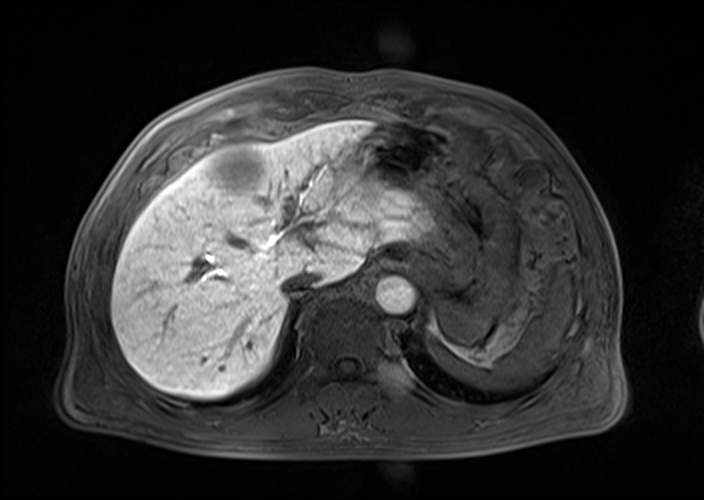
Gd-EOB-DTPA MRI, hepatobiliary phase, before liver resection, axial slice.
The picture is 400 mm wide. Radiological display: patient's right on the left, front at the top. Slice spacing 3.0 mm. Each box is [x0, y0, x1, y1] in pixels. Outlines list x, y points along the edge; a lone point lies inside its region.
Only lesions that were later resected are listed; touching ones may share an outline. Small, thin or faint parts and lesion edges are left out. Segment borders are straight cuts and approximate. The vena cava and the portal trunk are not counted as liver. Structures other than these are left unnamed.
{"liver": "outline 344,120 367,124 349,154 359,177 409,194 427,212 429,229 419,237 394,239 366,249 361,265 337,281 324,283 311,271 284,279 279,291 287,298 287,305 271,355 253,379 233,391 196,397 150,383 124,355 112,323 114,274 136,220 162,190 220,150 275,144", "spleen": "outline 558,282 565,282 569,292 567,321 561,326 559,339 525,377 504,379 498,373 498,362 518,349 528,326 550,307 554,284", "focal liver lesion": "[204, 148, 265, 191]; in segment IV; 37 mm across on this slice; hypointense to the surrounding liver"}